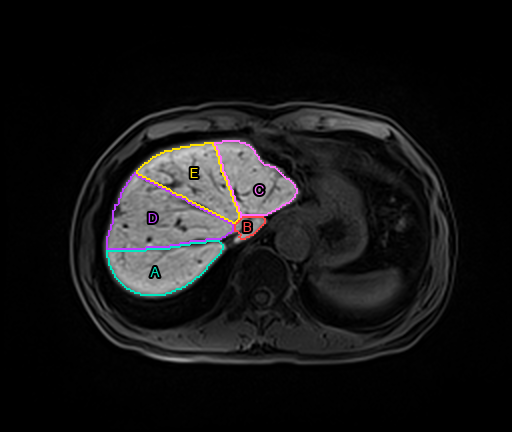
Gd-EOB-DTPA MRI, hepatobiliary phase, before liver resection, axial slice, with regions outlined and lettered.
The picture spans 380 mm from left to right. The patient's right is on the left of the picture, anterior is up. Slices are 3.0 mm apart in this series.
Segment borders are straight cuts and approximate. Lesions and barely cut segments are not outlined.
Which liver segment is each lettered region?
A: segment 7
B: segment 1
C: segment 2
D: segment 8
E: segment 4